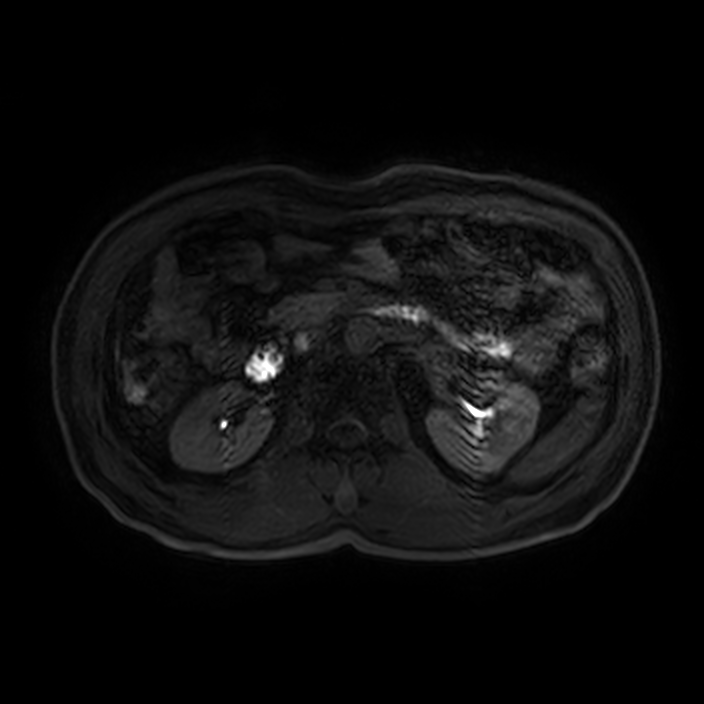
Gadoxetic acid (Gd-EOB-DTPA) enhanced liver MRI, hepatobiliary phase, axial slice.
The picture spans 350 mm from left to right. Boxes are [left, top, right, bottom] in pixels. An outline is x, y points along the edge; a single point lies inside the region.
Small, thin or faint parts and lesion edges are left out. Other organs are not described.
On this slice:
- Spleen: outline 574,416 583,416 589,422 589,435 585,436 585,443 547,475 531,483 520,483 516,479 518,466 542,443 544,436 553,434 560,424 565,424 568,418
- Right paraspinal muscle group (erector spinae): [190, 462, 343, 537]
- Left paraspinal muscle group (erector spinae): [356, 458, 503, 539]